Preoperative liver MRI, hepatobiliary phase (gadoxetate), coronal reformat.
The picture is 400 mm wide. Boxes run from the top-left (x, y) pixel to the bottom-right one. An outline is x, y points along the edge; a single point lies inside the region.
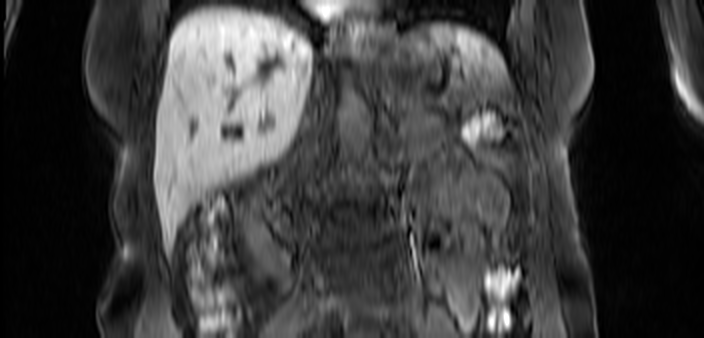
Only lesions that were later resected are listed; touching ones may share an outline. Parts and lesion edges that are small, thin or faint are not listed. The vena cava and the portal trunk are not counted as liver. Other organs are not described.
The liver lies at outline 215,5 224,5 227,11 253,11 265,21 274,21 275,32 306,37 313,59 311,93 303,101 297,130 281,157 274,163 263,163 250,179 215,184 207,199 187,210 185,220 177,223 171,252 166,252 152,165 168,48 174,27 185,16 192,11 212,11.